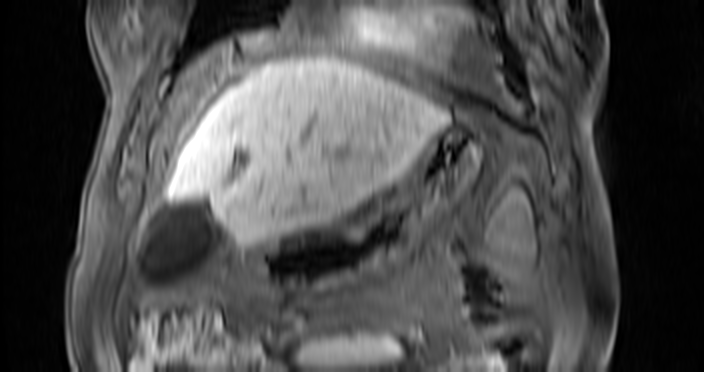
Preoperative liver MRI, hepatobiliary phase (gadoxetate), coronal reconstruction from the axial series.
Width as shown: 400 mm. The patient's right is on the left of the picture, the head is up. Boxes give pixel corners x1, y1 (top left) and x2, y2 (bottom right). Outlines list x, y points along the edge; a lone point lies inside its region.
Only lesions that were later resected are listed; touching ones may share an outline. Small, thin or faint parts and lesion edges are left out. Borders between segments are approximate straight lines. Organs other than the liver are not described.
S2: outline 307,58 356,58 379,76 392,76 397,87 412,87 435,105 442,105 449,111 449,121 246,121 244,111 256,103 258,94 268,93 271,87 290,87. S3 lies at outline 246,122 449,126 417,158 416,173 369,191 342,214 329,214 299,231 275,231 241,249 212,213 210,192 238,174 246,161. S4 lies at outline 275,58 305,62 290,86 259,92 243,111 249,138 233,146 227,179 211,185 198,202 171,202 168,193 182,146 210,106 225,87 238,87.
No lesion that was later resected is cut by this slice.